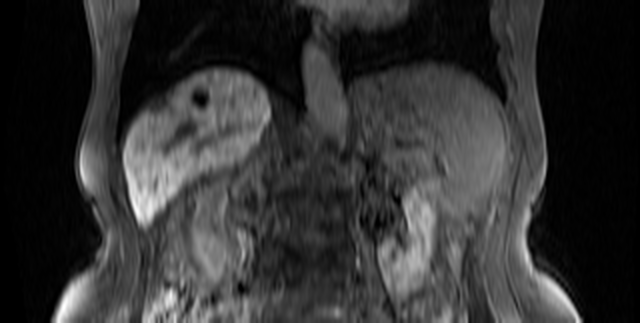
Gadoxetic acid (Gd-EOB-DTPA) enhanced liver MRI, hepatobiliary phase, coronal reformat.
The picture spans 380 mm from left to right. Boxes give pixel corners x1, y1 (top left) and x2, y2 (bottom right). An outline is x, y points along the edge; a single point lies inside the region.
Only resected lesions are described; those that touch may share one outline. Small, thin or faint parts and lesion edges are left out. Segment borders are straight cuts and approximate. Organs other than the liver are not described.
S6 lies at outline 139,116 267,119 259,139 241,160 190,176 148,221 139,221 124,170 124,147. S7 is seen at outline 198,71 239,71 241,76 250,76 265,92 269,114 146,115 147,111 160,111 166,106 182,82 190,81.